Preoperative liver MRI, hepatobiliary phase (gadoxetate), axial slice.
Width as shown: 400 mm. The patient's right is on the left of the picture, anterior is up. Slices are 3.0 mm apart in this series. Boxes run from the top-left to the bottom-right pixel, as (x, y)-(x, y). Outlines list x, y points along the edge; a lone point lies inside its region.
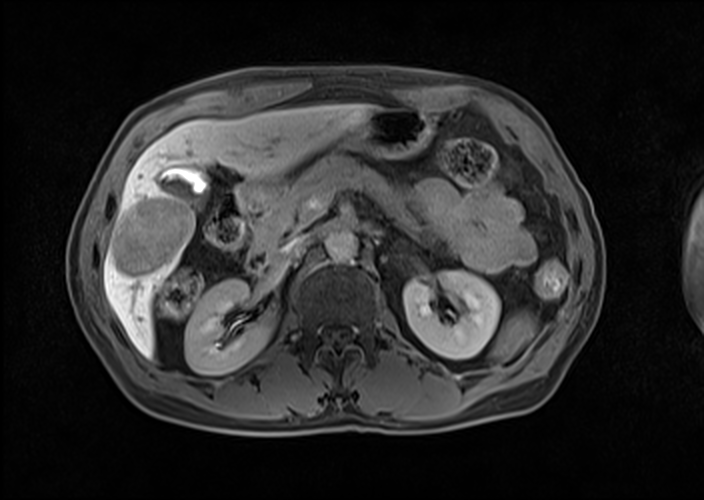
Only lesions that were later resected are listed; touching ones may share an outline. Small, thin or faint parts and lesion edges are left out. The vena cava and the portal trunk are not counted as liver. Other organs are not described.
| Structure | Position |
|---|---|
| liver | outline (326, 104) (373, 104) (373, 111) (351, 131) (263, 179) (240, 175) (221, 161) (182, 161) (153, 176) (156, 186) (191, 206) (195, 225) (175, 267) (153, 290) (149, 306) (153, 359) (146, 359) (134, 347) (104, 289) (104, 260) (124, 201) (126, 178) (136, 158) (152, 142) (190, 120) (235, 122) (268, 110) |
| spleen | outline (516, 316) (529, 318) (531, 329) (529, 333) (525, 334) (523, 343) (515, 351) (512, 351) (511, 355) (500, 357) (496, 355) (494, 346) (500, 337) (500, 332) (506, 329) (508, 320) |
| right paraspinal muscle group (erector spinae) | outline (282, 358) (293, 358) (295, 367) (302, 374) (313, 368) (327, 376) (329, 385) (315, 400) (317, 409) (311, 415) (300, 415) (291, 407) (281, 417) (244, 415) (228, 411) (212, 399) (212, 394) (222, 386) (255, 384) (260, 372) |
| left paraspinal muscle group (erector spinae) | outline (380, 354) (403, 360) (420, 376) (427, 374) (451, 382) (457, 390) (455, 403) (443, 411) (419, 417) (362, 413) (356, 407) (360, 394) (346, 389) (344, 372) (352, 364) (371, 370) |
| lesion | outline (150, 198) (183, 202) (195, 222) (193, 235) (165, 267) (149, 275) (126, 277) (114, 265) (112, 234) (136, 202); 54 mm across on this slice; hypointense relative to the liver |